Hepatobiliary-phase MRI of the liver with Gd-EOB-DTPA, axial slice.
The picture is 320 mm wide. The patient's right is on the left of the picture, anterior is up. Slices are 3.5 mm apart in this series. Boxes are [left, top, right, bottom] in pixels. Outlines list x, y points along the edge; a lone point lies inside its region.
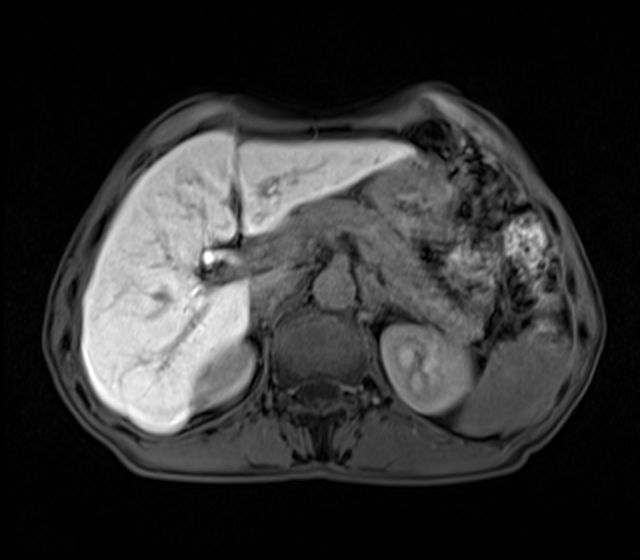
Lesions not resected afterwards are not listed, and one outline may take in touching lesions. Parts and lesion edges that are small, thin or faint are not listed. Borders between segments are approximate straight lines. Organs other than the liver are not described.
On this slice:
- Segment III: [238, 138, 417, 237]
- Segment IV: outline 210,132 227,134 237,148 237,175 227,196 235,231 227,239 210,235 165,199 138,185 160,158 180,144
- Segment V: outline 136,186 153,192 213,236 201,248 193,266 193,275 200,282 225,284 247,278 247,291 86,299 108,232
- Segment VI: [82, 292, 249, 433]
No resected lesion lies on this slice.